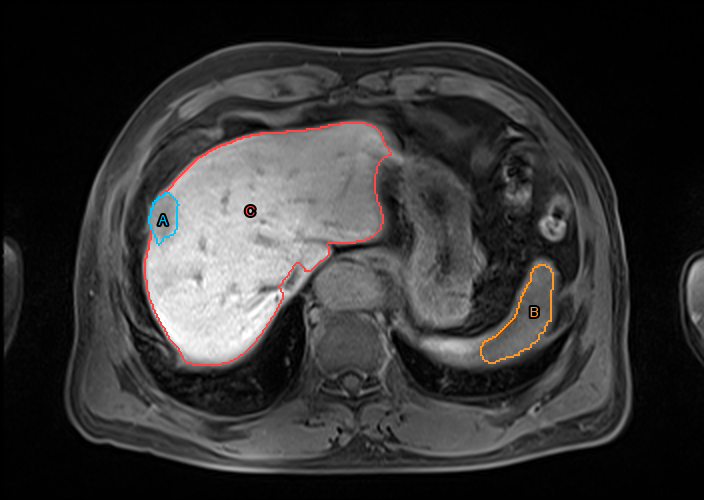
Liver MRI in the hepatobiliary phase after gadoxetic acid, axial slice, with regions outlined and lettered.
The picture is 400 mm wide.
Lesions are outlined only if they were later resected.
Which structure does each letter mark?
A: focal liver lesion (later resected)
B: spleen
C: liver